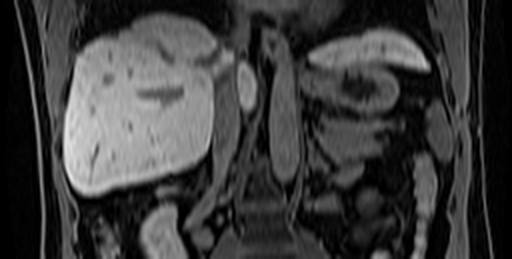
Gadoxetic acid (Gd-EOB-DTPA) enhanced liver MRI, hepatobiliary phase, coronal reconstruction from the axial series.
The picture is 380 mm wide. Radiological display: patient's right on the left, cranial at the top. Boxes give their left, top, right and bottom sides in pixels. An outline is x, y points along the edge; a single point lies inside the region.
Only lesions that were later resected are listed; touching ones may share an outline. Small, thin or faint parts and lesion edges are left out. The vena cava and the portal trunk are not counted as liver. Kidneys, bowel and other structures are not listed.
The liver lies at left=64, top=12, right=259, bottom=197 and left=306, top=28, right=429, bottom=72. The spleen is seen at left=428, top=101, right=451, bottom=157.
No lesion that was later resected is cut by this slice.